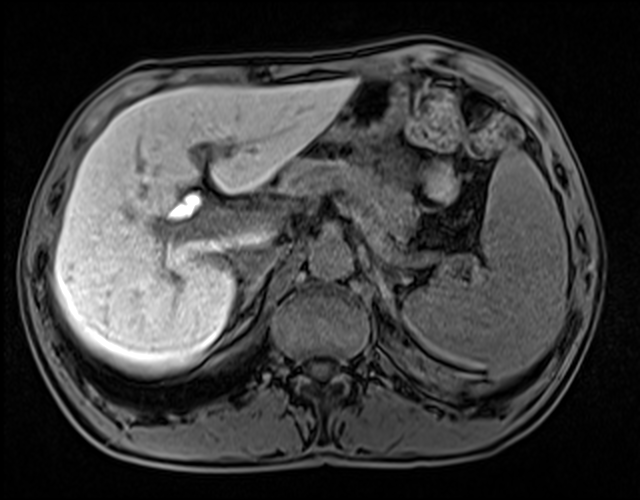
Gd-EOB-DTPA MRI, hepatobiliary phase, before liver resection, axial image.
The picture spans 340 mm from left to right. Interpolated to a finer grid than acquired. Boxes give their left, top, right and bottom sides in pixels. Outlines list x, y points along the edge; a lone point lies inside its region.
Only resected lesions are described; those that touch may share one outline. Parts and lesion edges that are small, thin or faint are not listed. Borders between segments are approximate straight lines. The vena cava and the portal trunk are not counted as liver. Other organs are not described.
The liver is seen at outline (344, 76) (359, 76) (361, 83) (333, 119) (249, 191) (228, 193) (212, 181) (209, 139) (189, 150) (197, 177) (175, 190) (163, 217) (182, 234) (221, 244) (217, 253) (233, 282) (231, 309) (205, 351) (177, 369) (155, 375) (122, 371) (94, 353) (74, 333) (62, 311) (56, 260) (78, 170) (110, 122) (150, 96) (180, 88) (289, 86) and point (251, 238). Spleen: outline (512, 150) (533, 166) (547, 190) (561, 234) (563, 287) (559, 323) (539, 351) (521, 363) (494, 369) (468, 363) (424, 341) (410, 325) (406, 306) (418, 292) (465, 302) (488, 289) (494, 279) (486, 249) (490, 196) (496, 168).